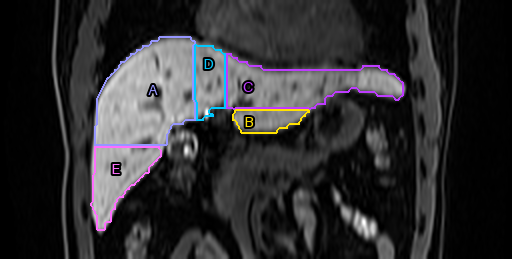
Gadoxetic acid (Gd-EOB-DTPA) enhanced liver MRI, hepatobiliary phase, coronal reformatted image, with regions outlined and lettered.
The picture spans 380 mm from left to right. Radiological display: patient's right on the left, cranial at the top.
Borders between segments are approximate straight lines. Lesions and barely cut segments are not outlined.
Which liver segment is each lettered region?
A: segment VIII
B: segment III
C: segment II
D: segment IV
E: segment V